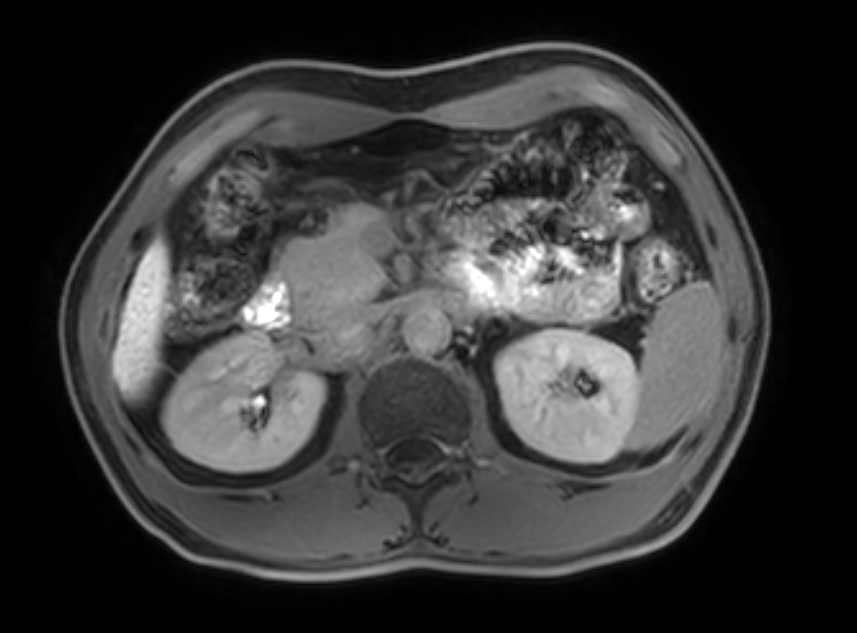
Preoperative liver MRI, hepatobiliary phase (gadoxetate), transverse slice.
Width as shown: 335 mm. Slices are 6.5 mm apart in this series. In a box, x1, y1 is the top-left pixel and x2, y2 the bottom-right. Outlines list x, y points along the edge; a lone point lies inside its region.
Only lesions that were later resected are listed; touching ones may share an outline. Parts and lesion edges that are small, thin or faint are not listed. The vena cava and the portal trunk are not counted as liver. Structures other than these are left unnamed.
Findings:
- Liver: outline 154,243 166,249 166,287 161,292 150,347 154,357 149,374 133,390 127,390 113,376 115,349 121,343 124,312 141,258
- Spleen: outline 690,285 712,288 715,296 720,327 717,361 693,411 666,439 644,447 638,443 637,427 655,312 671,292
- Right paraspinal muscle group: (338, 516)
- Left paraspinal muscle group: outline 481,477 546,483 557,487 563,499 629,484 643,486 647,493 625,518 581,539 546,547 452,546 448,536 434,534 436,520 427,528 427,503 444,487 472,484
No resected lesion lies on this slice.